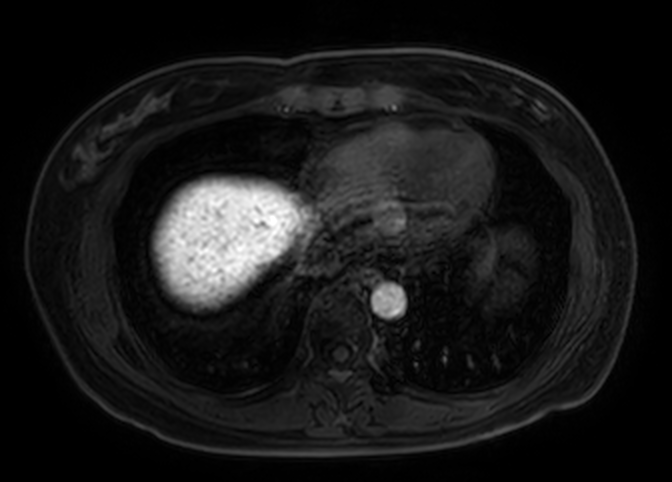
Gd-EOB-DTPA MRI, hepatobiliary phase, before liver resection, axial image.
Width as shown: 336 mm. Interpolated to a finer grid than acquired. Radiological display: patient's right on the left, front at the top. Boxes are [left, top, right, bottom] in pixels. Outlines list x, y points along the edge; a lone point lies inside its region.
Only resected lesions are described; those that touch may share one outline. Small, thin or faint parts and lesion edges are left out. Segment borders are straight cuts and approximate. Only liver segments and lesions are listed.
Couinaud segment IV: (259, 209). Couinaud segment VII lies at (210, 293). Couinaud segment VIII is seen at (193, 247).
No resected lesion lies on this slice.